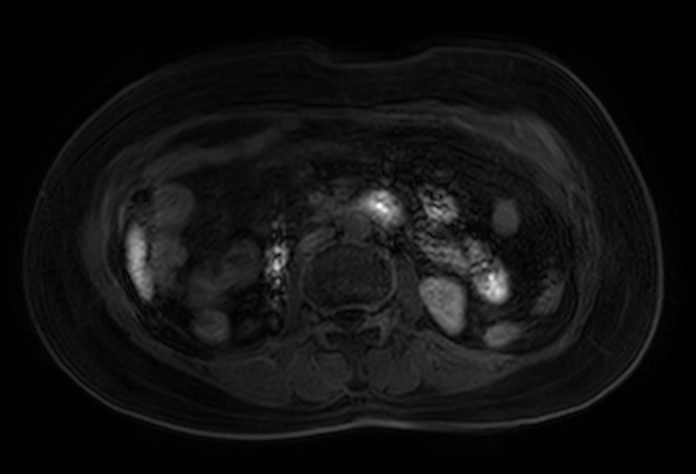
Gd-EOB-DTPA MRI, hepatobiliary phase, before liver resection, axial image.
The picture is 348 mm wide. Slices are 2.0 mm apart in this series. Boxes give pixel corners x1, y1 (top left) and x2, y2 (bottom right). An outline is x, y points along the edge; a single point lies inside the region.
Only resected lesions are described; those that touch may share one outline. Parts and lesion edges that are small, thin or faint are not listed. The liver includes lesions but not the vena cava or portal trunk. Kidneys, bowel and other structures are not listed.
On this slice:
- Liver: (136, 244)
- Right paraspinal musculature: x1=212 y1=340 x2=345 y2=405
- Left paraspinal musculature: x1=368 y1=338 x2=493 y2=393
No resected lesion lies on this slice.